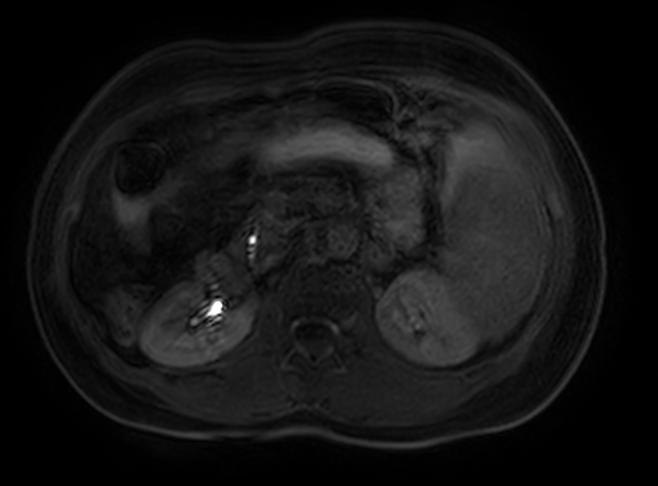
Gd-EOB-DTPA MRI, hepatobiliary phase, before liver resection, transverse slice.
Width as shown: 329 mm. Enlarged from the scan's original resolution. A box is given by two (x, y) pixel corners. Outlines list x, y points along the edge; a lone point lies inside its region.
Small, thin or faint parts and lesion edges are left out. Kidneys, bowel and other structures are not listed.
The spleen occupies (446, 140)-(537, 335).